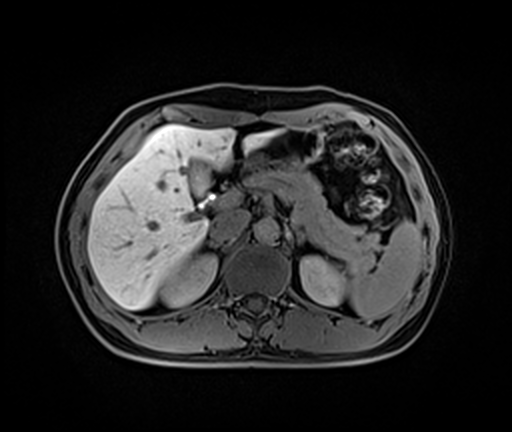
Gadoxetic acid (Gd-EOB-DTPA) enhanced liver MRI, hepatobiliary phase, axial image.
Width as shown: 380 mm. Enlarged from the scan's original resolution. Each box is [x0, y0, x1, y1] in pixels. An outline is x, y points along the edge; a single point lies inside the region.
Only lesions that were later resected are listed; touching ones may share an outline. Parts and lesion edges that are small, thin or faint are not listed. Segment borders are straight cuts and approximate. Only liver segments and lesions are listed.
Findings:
- Segment III: outline 270,130 279,131 275,135 272,135 263,145 260,145 255,149 250,149 249,151 244,149 244,138 246,136 249,136 250,134 257,134 258,132 269,132
- Segment IV: outline 168,126 185,126 198,130 231,128 235,132 231,144 231,159 223,167 216,167 199,157 186,159
- Segment V: outline 166,126 187,160 181,168 181,173 187,180 193,202 189,219 205,220 207,225 152,225 92,219 94,204 112,178 140,151 156,130
- Segment VI: outline 92,220 152,226 205,226 205,235 161,280 149,305 139,309 128,309 108,295 92,267 88,253 88,234
This slice passes through no resected lesion.